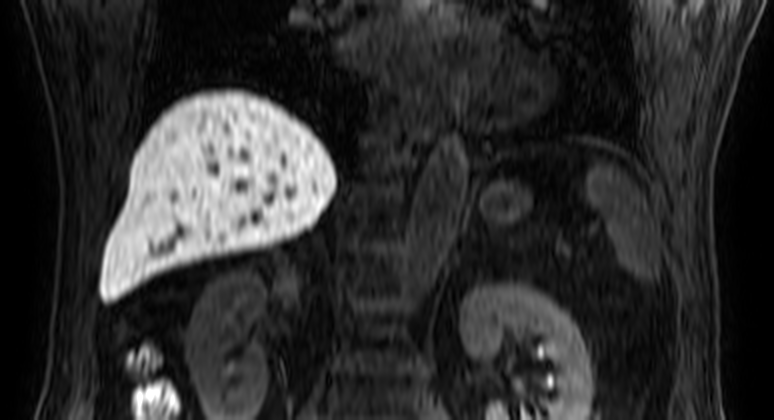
Gadoxetic acid (Gd-EOB-DTPA) enhanced liver MRI, hepatobiliary phase, coronal reconstruction from the axial series.
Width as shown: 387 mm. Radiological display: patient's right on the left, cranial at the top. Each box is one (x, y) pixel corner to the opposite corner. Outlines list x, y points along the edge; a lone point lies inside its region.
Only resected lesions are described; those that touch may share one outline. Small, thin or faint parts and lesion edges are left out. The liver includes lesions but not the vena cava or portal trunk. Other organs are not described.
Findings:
- Liver: (100, 92) to (333, 299)
- Spleen: (588, 160) to (661, 283)
This slice passes through no resected lesion.